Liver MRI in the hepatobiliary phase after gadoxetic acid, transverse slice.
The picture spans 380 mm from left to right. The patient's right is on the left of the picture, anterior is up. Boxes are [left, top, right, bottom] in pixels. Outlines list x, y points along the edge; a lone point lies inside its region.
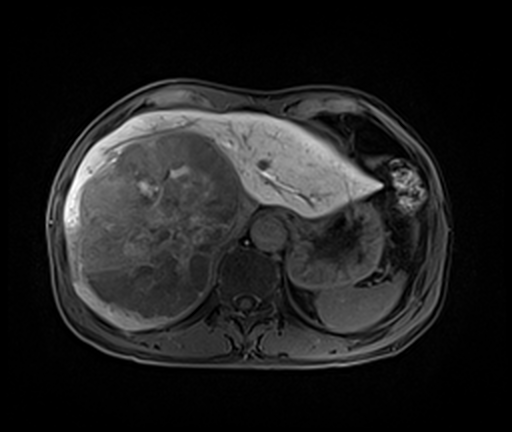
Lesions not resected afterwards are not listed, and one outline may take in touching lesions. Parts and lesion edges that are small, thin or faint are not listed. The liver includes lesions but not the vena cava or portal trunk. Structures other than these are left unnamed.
Findings:
- Liver: outline 170,108 218,114 249,110 289,120 333,146 356,172 377,176 383,187 359,199 352,195 327,213 309,215 285,203 260,201 244,187 257,207 237,218 217,248 215,277 203,297 167,325 122,327 94,311 70,281 66,200 84,160 102,138 146,110
- Spleen: outline 398,274 403,274 407,278 407,283 397,301 381,319 355,329 332,329 326,320 320,317 316,300 324,292 369,290 379,286 380,282 393,280
- Hepatic lesion: outline 178,128 197,130 217,142 239,176 241,209 213,254 201,299 187,313 140,323 100,301 82,277 84,198 92,178 103,174 116,152 134,138; 150 mm across on this slice; hypointense to the surrounding liver